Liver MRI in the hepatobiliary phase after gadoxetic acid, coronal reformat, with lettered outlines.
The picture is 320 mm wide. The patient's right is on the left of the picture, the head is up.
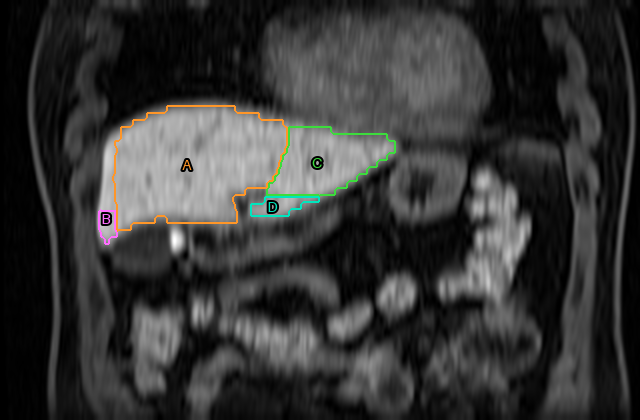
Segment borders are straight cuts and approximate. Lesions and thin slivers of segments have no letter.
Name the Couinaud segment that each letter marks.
A: segment 4
B: segment 5
C: segment 2
D: segment 3